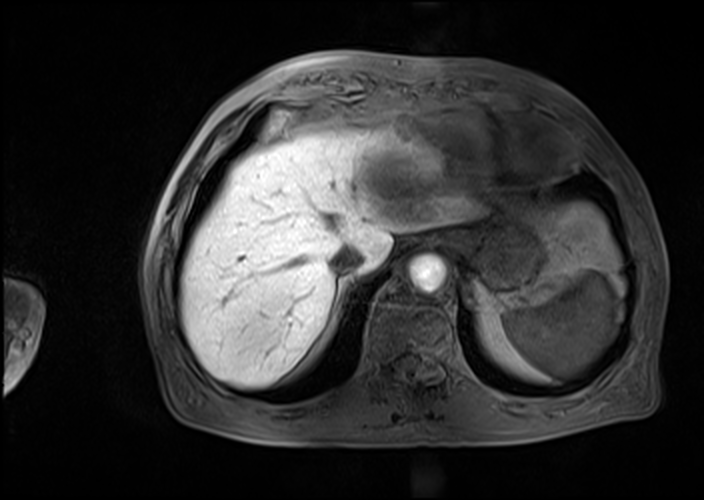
Liver MRI in the hepatobiliary phase after gadoxetic acid, axial slice.
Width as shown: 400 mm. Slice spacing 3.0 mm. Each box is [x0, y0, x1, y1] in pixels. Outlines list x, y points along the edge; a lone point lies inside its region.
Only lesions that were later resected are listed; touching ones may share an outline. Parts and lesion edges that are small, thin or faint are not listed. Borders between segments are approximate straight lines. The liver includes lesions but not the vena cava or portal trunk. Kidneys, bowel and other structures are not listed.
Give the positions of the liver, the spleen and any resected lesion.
Liver: outline 398,116 411,116 418,132 445,142 469,166 481,217 392,233 391,251 365,275 358,273 364,256 351,245 342,247 329,262 333,297 325,323 303,355 259,387 212,377 184,339 178,288 194,232 234,166 304,134 375,130 391,126. The spleen lies at [510, 282, 605, 371]. The liver lesion occupies [364, 156, 471, 225] and [392, 116, 415, 141], lying in segment 2, 62 mm across on this slice (largest piece), darker than the surrounding parenchyma.